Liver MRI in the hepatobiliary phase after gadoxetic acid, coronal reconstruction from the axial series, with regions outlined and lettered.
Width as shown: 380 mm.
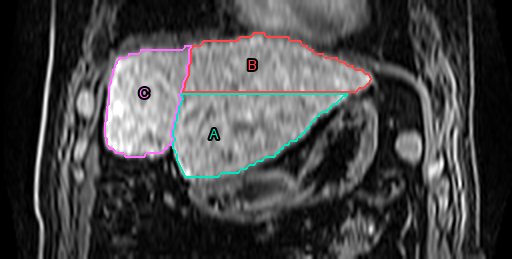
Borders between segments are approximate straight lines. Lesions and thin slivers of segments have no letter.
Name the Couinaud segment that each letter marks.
A: segment III
B: segment II
C: segment IV